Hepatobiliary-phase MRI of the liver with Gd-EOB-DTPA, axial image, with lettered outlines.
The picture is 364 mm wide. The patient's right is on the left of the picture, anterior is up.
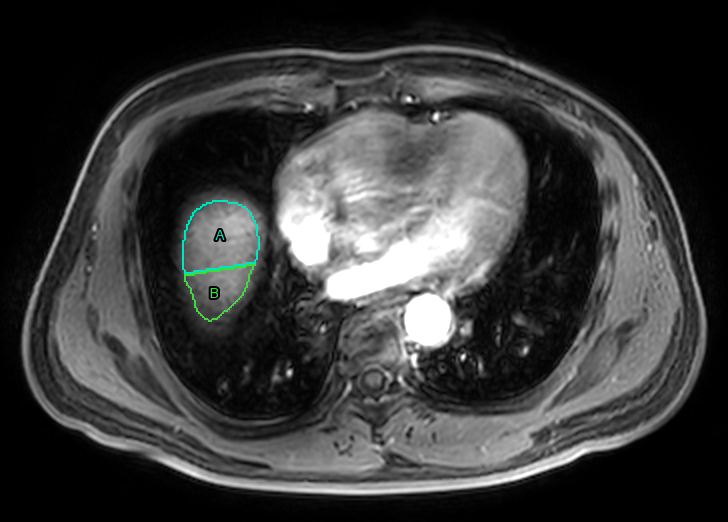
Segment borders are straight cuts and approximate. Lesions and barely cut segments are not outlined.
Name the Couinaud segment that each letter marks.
A: segment VIII
B: segment VII